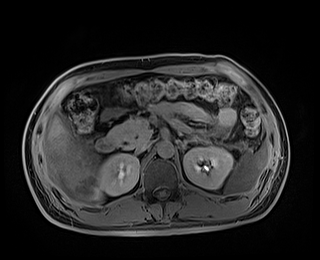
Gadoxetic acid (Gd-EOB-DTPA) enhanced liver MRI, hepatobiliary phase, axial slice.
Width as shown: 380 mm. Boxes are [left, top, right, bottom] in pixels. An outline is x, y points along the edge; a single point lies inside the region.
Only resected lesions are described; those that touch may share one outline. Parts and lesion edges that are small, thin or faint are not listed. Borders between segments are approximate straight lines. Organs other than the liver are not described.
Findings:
- S5: (64, 149)
- S6: (79, 178)
- Focal liver lesion: outline 56,126 62,127 93,156 96,166 94,178 96,196 93,199 86,200 76,196 63,183 48,149 49,134; located in S5 and S6; measuring 98 mm on this slice